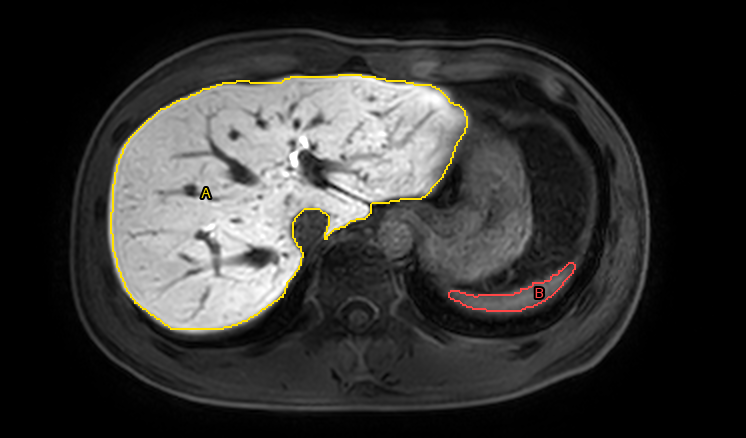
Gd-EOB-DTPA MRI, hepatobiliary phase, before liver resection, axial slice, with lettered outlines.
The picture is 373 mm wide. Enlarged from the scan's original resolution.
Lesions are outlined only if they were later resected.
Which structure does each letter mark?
A: liver
B: spleen